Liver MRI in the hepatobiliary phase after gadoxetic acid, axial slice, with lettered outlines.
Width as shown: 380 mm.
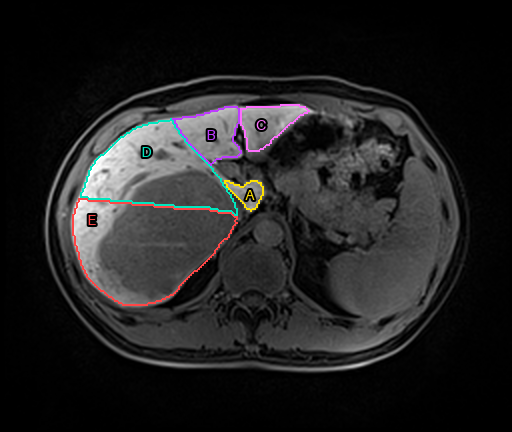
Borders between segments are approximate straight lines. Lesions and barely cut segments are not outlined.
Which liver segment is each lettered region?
A: segment 1
B: segment 4
C: segment 3
D: segment 8
E: segment 7